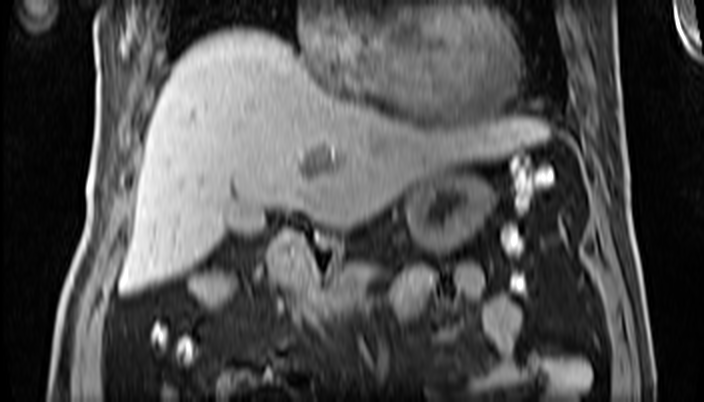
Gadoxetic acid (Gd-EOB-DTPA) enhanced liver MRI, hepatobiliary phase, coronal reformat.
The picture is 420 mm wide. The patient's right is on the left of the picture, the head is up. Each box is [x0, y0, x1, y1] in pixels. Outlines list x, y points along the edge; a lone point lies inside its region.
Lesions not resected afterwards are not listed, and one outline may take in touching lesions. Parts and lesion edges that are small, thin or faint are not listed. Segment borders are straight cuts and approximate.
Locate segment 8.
Outline 203,40 223,46 217,51 219,63 229,74 213,79 201,91 219,109 206,110 193,119 201,126 223,126 215,139 229,164 143,165 152,111 162,86 182,56.
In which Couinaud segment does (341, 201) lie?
Segment 3.
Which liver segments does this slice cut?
Segments 2, 3, 4, 5 and 8.